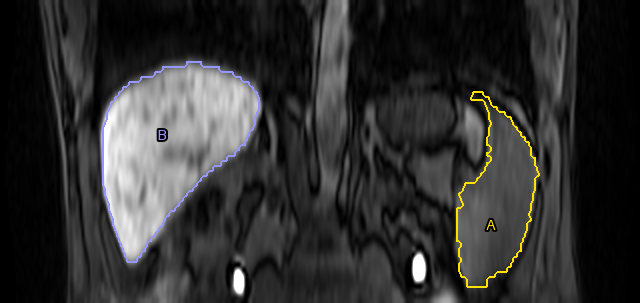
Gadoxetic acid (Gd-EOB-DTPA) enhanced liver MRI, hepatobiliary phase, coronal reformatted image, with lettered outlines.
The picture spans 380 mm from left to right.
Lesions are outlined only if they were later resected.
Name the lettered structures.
A: spleen
B: liver